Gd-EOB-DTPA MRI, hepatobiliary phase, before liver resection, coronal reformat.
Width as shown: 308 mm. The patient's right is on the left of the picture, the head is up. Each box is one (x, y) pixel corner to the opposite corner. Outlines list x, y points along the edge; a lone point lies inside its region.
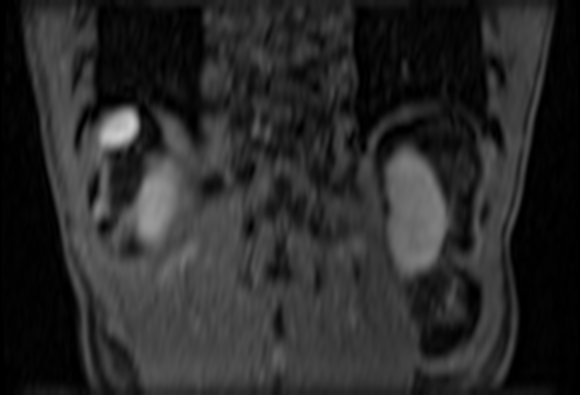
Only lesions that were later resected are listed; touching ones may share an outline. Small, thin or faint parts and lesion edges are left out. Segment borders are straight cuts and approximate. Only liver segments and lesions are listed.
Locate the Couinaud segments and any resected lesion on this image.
Segment VII: (102, 112) to (137, 144).
No resected lesion lies on this slice.